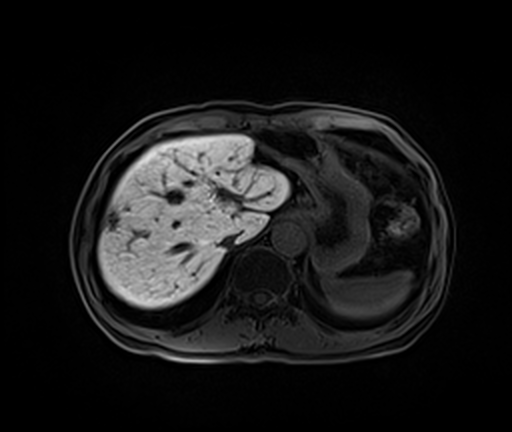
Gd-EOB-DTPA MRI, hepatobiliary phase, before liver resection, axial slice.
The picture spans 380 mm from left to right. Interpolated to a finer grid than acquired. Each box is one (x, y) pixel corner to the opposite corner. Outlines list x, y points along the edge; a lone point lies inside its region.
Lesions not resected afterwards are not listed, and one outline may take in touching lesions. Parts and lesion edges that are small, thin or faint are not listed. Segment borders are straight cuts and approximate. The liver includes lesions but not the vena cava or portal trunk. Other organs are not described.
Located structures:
- Liver: outline 220,134 249,138 253,142 249,161 258,168 279,172 287,180 289,191 285,199 265,212 267,223 253,237 238,241 238,234 230,233 219,242 223,255 213,273 195,291 169,305 142,307 130,303 106,283 98,257 102,224 120,180 132,164 158,144
- Spleen: outline 400,270 413,272 413,283 407,295 401,301 377,313 340,311 320,285 320,276 324,274 344,280 369,280
- Hepatic lesion 1: outline 112,208 117,210 117,213 121,218 121,223 119,224 119,229 117,231 108,233 104,229 104,218 106,217 106,212; located in S8; longest diameter 20 mm here; darker than the surrounding parenchyma
- Hepatic lesion 2: outline 170,188 179,188 183,192 185,199 181,205 170,205 166,201 166,192; in S4 and S8; longest diameter 15 mm here; hypointense relative to the liver